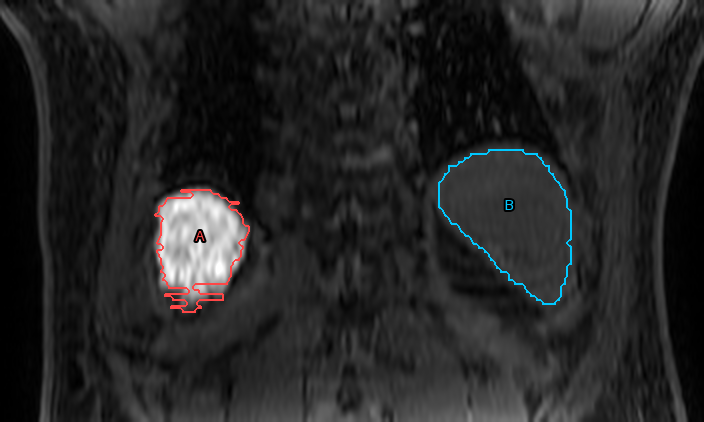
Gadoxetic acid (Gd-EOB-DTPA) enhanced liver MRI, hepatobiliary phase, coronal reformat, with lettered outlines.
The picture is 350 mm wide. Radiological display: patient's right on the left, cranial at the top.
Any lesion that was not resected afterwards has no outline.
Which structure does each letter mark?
A: liver
B: spleen